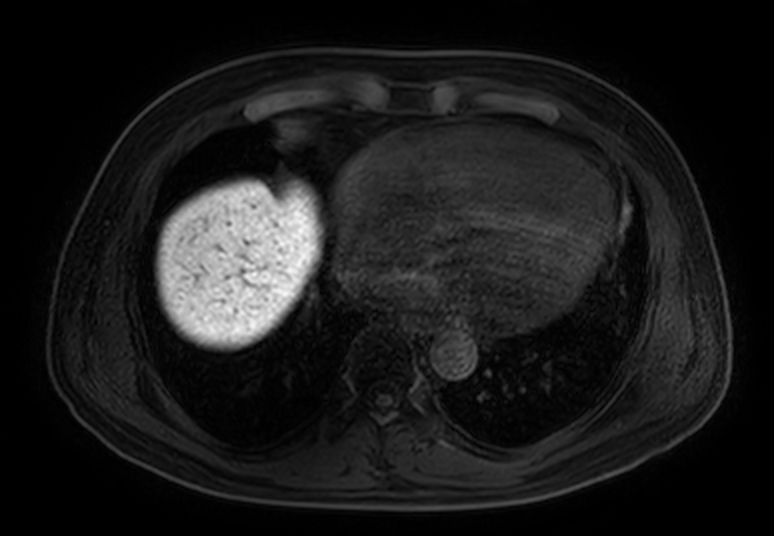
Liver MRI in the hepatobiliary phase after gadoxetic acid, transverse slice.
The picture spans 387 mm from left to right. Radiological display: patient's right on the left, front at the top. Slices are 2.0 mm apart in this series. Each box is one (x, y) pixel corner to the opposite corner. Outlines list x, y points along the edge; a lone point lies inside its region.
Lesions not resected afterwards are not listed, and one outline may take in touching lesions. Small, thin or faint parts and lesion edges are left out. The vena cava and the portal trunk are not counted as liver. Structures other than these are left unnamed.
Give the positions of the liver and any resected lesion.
The liver occupies outline 284,174 288,182 305,182 315,192 321,212 319,257 313,271 297,284 293,307 281,321 245,343 210,345 190,339 170,319 163,301 160,307 156,295 156,240 159,250 168,218 196,192 214,182 234,176 271,180.
This slice passes through no resected lesion.